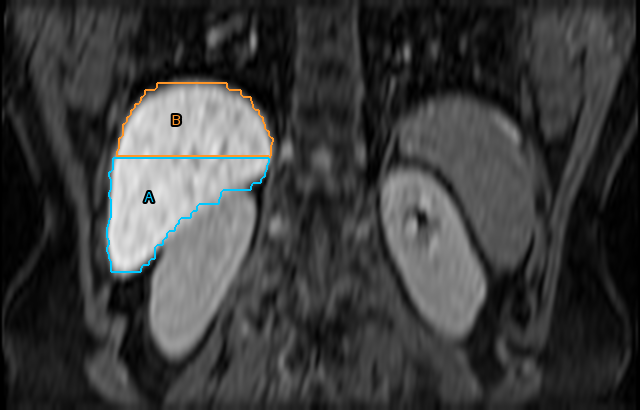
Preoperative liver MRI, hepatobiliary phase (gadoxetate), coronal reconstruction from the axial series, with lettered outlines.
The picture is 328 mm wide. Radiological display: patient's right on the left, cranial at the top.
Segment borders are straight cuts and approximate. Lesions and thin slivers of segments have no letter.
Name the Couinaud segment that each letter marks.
A: segment VI (right posterior section, inferior)
B: segment VII (right posterior section, superior)